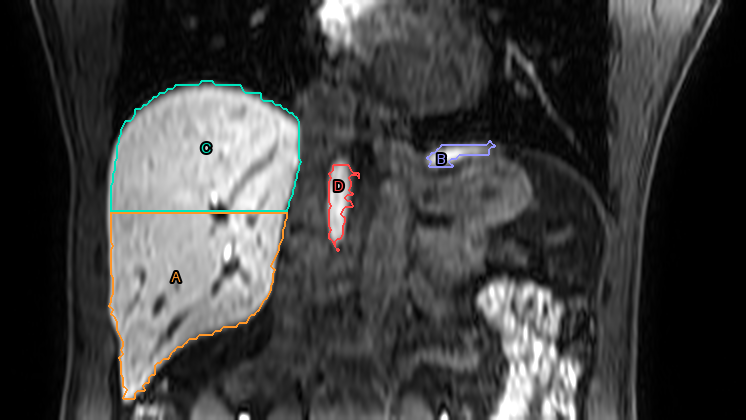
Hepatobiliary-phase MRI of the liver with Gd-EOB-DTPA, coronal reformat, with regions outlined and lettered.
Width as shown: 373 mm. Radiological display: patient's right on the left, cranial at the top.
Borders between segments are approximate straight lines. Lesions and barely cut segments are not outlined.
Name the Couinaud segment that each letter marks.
A: segment V (right anterior section, inferior)
B: segment II (left lateral section, superior)
C: segment VIII (right anterior section, superior)
D: segment I (caudate lobe)